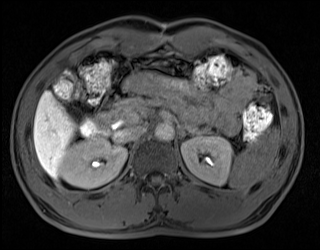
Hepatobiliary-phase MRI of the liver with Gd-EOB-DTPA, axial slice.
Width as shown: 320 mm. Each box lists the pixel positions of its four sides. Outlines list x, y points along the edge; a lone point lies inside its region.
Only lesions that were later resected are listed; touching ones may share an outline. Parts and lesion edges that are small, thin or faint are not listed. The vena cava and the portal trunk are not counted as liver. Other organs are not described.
{"liver": "outline (45, 92) (51, 94) (58, 107) (72, 125) (71, 134) (64, 147) (55, 176) (52, 176) (41, 164) (34, 143) (35, 115) (39, 101)", "spleen": "outline (275, 129) (278, 130) (278, 143) (267, 170) (254, 182) (238, 187) (233, 186) (230, 178) (232, 175) (232, 165) (236, 157) (255, 147) (271, 130)", "right back muscle group (paraspinal)": "outline (126, 186) (132, 188) (138, 203) (142, 201) (143, 194) (151, 194) (153, 198) (147, 217) (138, 223) (126, 224) (124, 220) (119, 226) (95, 226) (81, 220) (74, 213) (73, 205) (76, 202) (97, 200)", "left back muscle group (paraspinal)": "outline (183, 184) (190, 184) (209, 197) (227, 194) (238, 196) (244, 202) (247, 211) (239, 218) (211, 226) (195, 226) (190, 220) (171, 218) (161, 204) (161, 197) (168, 194) (173, 203) (178, 205)"}